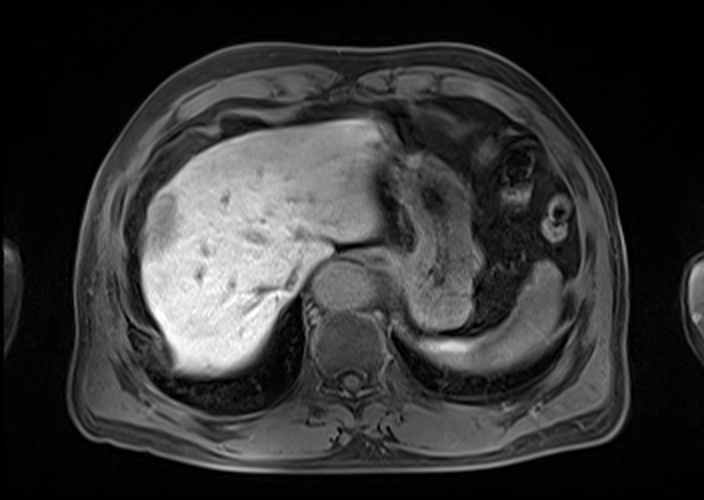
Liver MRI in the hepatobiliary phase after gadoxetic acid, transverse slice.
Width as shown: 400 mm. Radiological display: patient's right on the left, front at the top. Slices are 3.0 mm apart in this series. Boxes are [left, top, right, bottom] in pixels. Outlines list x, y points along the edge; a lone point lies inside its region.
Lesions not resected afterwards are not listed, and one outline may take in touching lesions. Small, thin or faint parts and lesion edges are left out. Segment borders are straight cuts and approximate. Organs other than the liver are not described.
S1: outline 300,236 321,238 331,244 331,253 307,271 296,265 288,253 290,244. S2 lies at [302, 120, 379, 241]. S4 occupies outline 296,126 303,128 309,235 296,237 289,247 152,203 154,194 165,188 194,156 208,148 252,132. S7: outline 270,288 281,288 285,294 285,301 277,310 271,327 247,359 221,371 182,369 174,348 150,309. S8: outline 152,204 287,248 293,267 279,287 150,307 142,283 144,248 140,236. The hepatic lesion is seen at [140, 190, 181, 253], located in S8, partly also S4, 38 mm across on this slice, darker than the surrounding parenchyma.